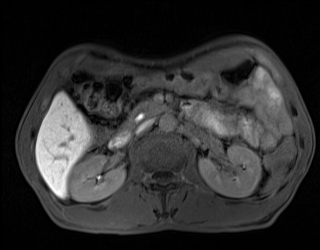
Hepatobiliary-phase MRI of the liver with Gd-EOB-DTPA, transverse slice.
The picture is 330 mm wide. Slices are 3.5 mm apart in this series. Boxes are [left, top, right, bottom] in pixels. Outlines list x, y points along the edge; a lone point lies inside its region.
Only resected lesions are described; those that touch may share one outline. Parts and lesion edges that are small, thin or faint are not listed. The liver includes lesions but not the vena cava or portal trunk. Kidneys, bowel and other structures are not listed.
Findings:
- Liver: [36, 91, 91, 199]
- Spleen: outline 281,168 283,168 285,170 285,172 280,181 270,191 262,192 261,191 262,188 267,184 273,173 276,172
- Right paraspinal muscle group (erector spinae): (132, 207)
- Left paraspinal muscle group (erector spinae): (194, 205)
No lesion that was later resected is cut by this slice.